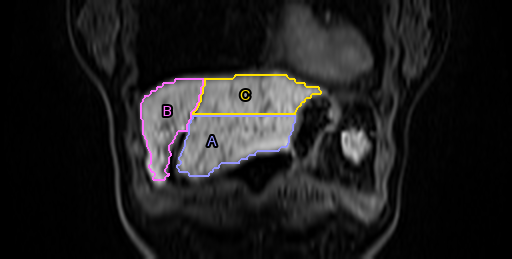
Hepatobiliary-phase MRI of the liver with Gd-EOB-DTPA, coronal reconstruction from the axial series, with regions outlined and lettered.
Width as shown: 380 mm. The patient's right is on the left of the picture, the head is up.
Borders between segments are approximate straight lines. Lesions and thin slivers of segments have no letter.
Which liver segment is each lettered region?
A: Couinaud segment III
B: Couinaud segment IV
C: Couinaud segment II